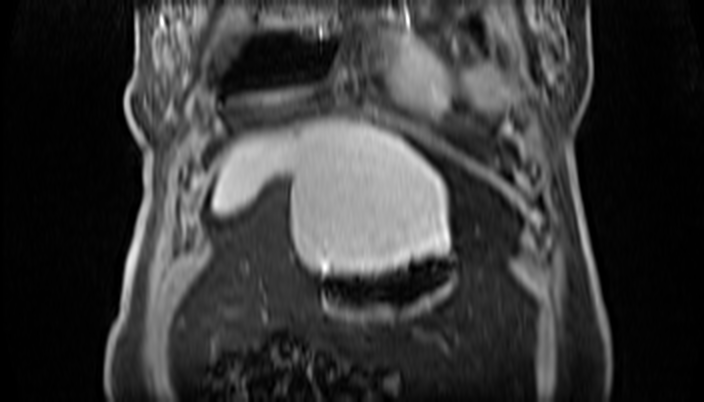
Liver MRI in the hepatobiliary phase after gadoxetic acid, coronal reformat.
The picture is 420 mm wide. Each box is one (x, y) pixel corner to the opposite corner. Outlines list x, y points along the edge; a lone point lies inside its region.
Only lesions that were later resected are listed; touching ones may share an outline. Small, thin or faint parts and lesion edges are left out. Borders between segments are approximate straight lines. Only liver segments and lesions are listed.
Segment 2 lies at outline 322,121 353,121 355,126 373,126 375,131 385,131 387,136 398,136 425,166 431,167 433,175 296,175 297,171 304,169 310,152 320,149 324,131 328,129. Segment 3 lies at outline 296,176 442,176 447,192 449,249 444,255 419,255 404,265 307,265 300,259 290,229 292,187. Segment 4 is seen at outline 308,121 321,121 327,129 319,149 309,152 303,169 295,175 273,175 251,204 241,205 236,215 215,215 214,187 224,174 220,164 224,152 253,136 292,131.